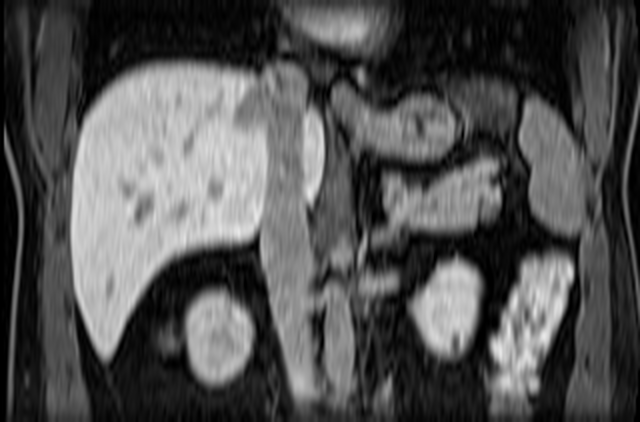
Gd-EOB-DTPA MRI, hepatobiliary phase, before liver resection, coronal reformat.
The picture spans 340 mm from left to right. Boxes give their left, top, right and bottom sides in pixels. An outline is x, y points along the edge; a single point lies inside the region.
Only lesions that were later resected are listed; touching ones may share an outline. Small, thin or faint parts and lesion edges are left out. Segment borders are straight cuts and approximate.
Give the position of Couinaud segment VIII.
Outline (157, 59) (200, 59) (203, 66) (228, 66) (231, 73) (249, 74) (253, 80) (251, 97) (259, 113) (259, 123) (267, 133) (265, 190) (74, 190) (74, 166) (88, 113) (115, 79) (134, 73) (137, 66) (154, 66).
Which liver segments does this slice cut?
Couinaud segments I, V, VI and VIII.
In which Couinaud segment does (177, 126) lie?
Couinaud segment VIII.
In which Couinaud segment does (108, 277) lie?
Couinaud segment VI.
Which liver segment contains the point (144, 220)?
Couinaud segment V.
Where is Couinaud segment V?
Outline (73, 191) (265, 191) (265, 196) (259, 222) (250, 236) (225, 236) (222, 243) (191, 243) (188, 250) (129, 250) (126, 243) (101, 243) (98, 236) (74, 235).